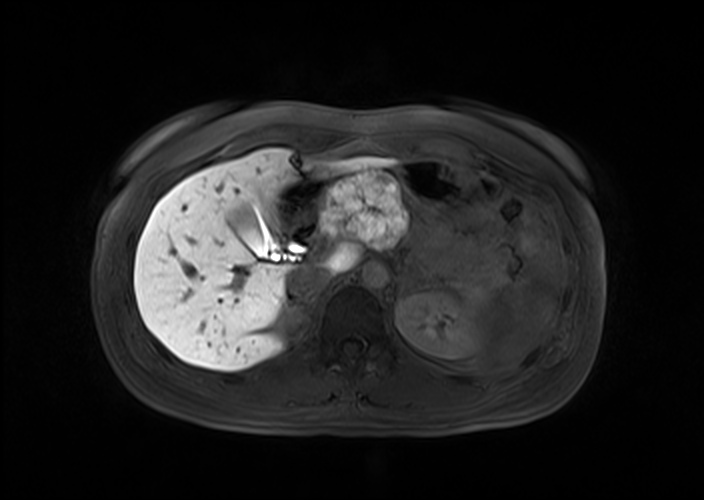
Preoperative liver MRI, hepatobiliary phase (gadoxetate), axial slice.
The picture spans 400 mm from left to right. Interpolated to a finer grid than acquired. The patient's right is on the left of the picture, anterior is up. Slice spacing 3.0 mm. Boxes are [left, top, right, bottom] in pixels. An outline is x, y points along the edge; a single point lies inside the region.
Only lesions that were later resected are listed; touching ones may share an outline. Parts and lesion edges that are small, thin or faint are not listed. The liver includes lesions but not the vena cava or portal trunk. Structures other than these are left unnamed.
{"liver": "outline 264,148 285,148 293,152 287,161 301,179 284,187 269,201 246,201 238,195 223,206 223,211 225,225 258,262 285,266 285,301 271,324 283,336 283,349 277,355 239,371 218,371 188,363 174,355 142,321 134,293 138,242 154,206 178,182 208,166 219,166 and outline 354,156 397,160 397,165 383,168 397,176 401,199 407,210 407,233 393,249 378,251 357,241 336,241 324,235 316,223 316,214 324,203 328,186 348,175 338,173 322,179 318,175 318,164 and outline 340,244 353,244 354,246 357,246 359,255 357,256 355,263 350,265 347,269 342,269 341,271 332,271 328,267 326,260 328,259 330,252", "spleen": "outline 530,268 532,272 543,274 547,295 551,296 551,317 547,318 535,345 524,349 519,357 498,359 492,351 492,342 498,335 498,324 502,319 502,298 514,287 514,282 528,275", "right paraspinal muscle group (erector spinae)": "(294, 384)", "left paraspinal muscle group (erector spinae)": "(401, 387)", "focal liver lesion": "outline 368,168 383,168 397,176 407,212 405,237 387,251 372,249 357,241 336,241 324,235 316,223 316,214 324,203 328,186 342,176; 54 mm across on this slice"}